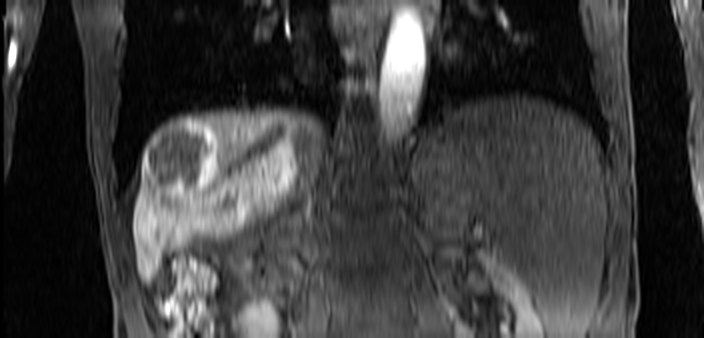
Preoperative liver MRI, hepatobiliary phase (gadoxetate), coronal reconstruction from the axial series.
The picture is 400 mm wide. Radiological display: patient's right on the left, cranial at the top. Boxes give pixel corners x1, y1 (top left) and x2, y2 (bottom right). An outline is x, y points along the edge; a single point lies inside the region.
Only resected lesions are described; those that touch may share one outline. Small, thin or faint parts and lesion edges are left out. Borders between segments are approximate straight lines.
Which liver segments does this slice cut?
Segments 5, 6, 7 and 8.
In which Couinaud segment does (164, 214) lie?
Segment 5.
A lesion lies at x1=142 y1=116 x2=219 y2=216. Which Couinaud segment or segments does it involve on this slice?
Segment 8, partly also segment 5.
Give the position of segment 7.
Outline 219,116 276,116 287,137 304,137 305,141 293,149 299,183 243,179 240,170 248,159 232,154 244,151 240,143 250,128 206,125.
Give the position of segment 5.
Outline 140,185 257,185 259,190 273,191 263,199 267,206 275,206 275,215 268,221 249,221 240,231 165,242 157,273 145,284 136,273 132,230.
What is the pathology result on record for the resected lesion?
Hepatocellular carcinoma.